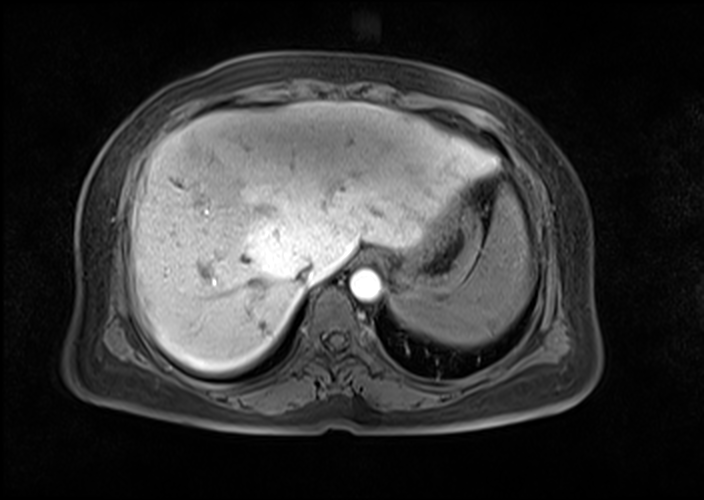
Hepatobiliary-phase MRI of the liver with Gd-EOB-DTPA, axial slice.
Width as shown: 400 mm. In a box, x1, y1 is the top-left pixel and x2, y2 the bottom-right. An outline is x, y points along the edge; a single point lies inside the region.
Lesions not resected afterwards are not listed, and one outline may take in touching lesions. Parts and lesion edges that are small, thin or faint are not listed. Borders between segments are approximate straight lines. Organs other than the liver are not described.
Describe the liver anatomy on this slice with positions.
S1 occupies outline 330,234 343,234 350,240 357,240 357,253 354,253 351,259 348,259 333,275 324,277 308,289 308,276 310,275 308,254 320,240 327,238. S2: outline 336,100 371,102 408,116 425,118 450,136 493,152 501,167 462,189 437,225 405,253 375,243 358,243 357,239 350,239 343,233 332,233 332,144. S4: outline 310,100 333,100 333,143 331,233 320,239 308,253 226,146 198,116 218,112 263,112. S7 occupies outline 292,272 297,272 295,279 301,282 301,299 295,311 265,347 235,369 202,371 186,365 150,335 134,301 134,290 281,278 293,276. S8 lies at outline 196,118 203,120 217,141 225,146 307,252 307,265 292,271 293,275 138,289 136,264 132,261 132,218 138,178 154,146.
No resected lesion lies on this slice.